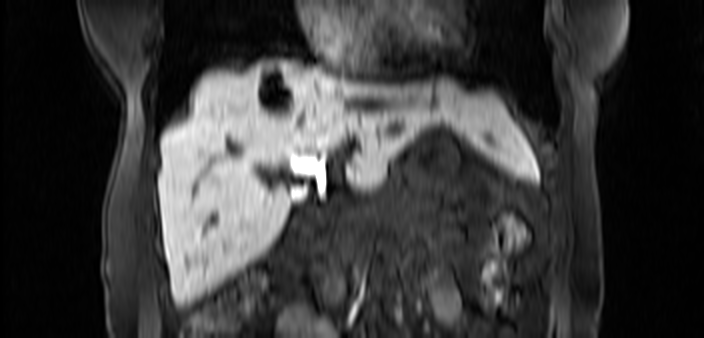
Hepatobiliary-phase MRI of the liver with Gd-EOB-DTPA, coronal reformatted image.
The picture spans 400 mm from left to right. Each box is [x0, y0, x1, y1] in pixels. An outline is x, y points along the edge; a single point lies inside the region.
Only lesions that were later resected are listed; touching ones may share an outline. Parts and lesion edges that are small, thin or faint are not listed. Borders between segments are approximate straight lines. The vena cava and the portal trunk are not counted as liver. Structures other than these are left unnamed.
The liver lies at outline 251,63 302,63 345,85 455,85 461,95 490,90 527,138 539,183 497,168 452,126 431,126 391,159 378,189 355,189 344,170 360,143 355,132 341,136 323,157 261,175 289,196 271,246 177,305 158,220 158,138 186,114 190,91 205,74. The spleen is seen at outline 522,180 533,180 533,183 541,191 541,194 545,196 545,199 549,202 549,209 546,216 537,216 536,207 528,204 530,196 528,194 520,194 520,191 526,188 526,186 522,183.
This slice passes through no resected lesion.